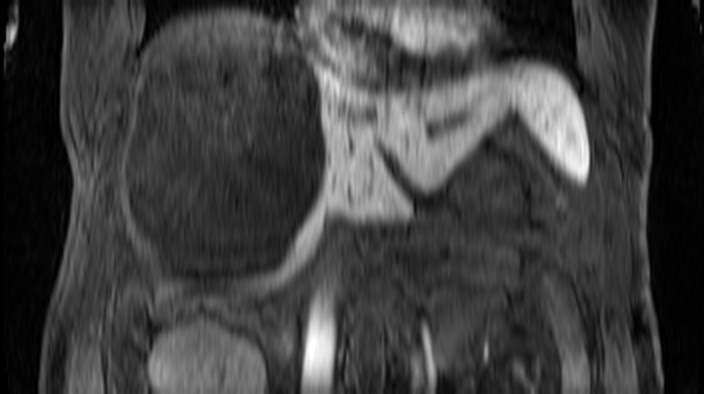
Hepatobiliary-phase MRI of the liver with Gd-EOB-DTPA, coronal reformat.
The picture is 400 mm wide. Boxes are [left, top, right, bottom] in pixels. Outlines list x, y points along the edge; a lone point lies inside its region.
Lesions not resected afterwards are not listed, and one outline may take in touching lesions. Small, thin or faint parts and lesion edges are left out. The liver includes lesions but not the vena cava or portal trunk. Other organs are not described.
The liver lies at outline 191,6 266,12 303,44 307,62 356,80 361,92 422,92 548,62 577,93 589,177 565,178 518,112 505,110 442,190 413,190 381,149 410,221 325,214 311,263 262,301 155,301 122,220 122,155 144,50. Lesion: outline 185,31 280,31 273,47 298,49 321,81 325,189 293,257 261,278 262,301 167,301 126,232 132,223 124,220 122,155 146,56, longest diameter 166 mm here, hypointense relative to the liver.